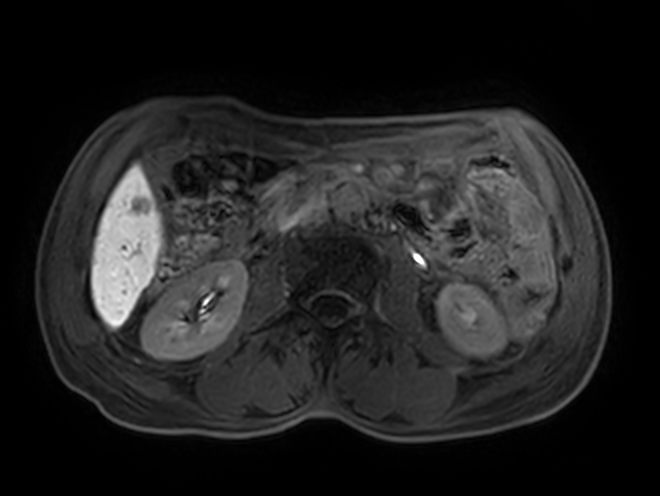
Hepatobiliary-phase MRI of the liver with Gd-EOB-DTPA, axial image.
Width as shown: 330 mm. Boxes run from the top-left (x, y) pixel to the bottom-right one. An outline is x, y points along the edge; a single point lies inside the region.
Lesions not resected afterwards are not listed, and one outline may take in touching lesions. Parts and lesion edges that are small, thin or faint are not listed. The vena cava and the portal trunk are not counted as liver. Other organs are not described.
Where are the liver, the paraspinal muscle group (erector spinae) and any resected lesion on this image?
The liver is seen at (92, 168) to (159, 325). The right paraspinal muscle group (erector spinae) lies at (198, 332) to (313, 417). The left paraspinal muscle group (erector spinae) lies at (342, 350) to (455, 419). The liver lesion is seen at (132, 196) to (151, 213), measuring 11 mm on this slice, darker than the surrounding parenchyma.